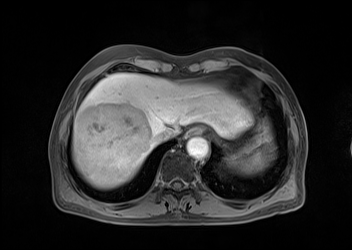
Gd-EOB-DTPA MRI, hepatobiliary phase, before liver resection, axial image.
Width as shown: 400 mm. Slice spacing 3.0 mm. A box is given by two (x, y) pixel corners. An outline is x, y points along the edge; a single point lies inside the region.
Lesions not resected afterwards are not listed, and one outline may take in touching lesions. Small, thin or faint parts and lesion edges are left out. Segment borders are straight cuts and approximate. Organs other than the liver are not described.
Segment II (left lateral section, superior) is seen at (177, 85)-(253, 136). Segment IV (left medial section) is seen at outline (120, 73) (140, 74) (164, 79) (178, 85) (190, 85) (176, 124) (165, 124) (107, 78) (111, 75). Segment VII (right posterior section, superior) lies at outline (153, 141) (156, 141) (156, 143) (143, 158) (135, 172) (127, 180) (114, 188) (104, 189) (92, 185) (83, 179) (83, 176) (76, 168) (76, 164) (74, 162). Segment VIII (right anterior section, superior) is seen at outline (106, 78) (161, 121) (164, 124) (164, 128) (155, 137) (156, 140) (74, 161) (75, 119) (80, 107) (90, 92). The focal liver lesion lies at (73, 102)-(152, 189), located in segment VIII, extending into segment VII, measuring 104 mm on this slice.